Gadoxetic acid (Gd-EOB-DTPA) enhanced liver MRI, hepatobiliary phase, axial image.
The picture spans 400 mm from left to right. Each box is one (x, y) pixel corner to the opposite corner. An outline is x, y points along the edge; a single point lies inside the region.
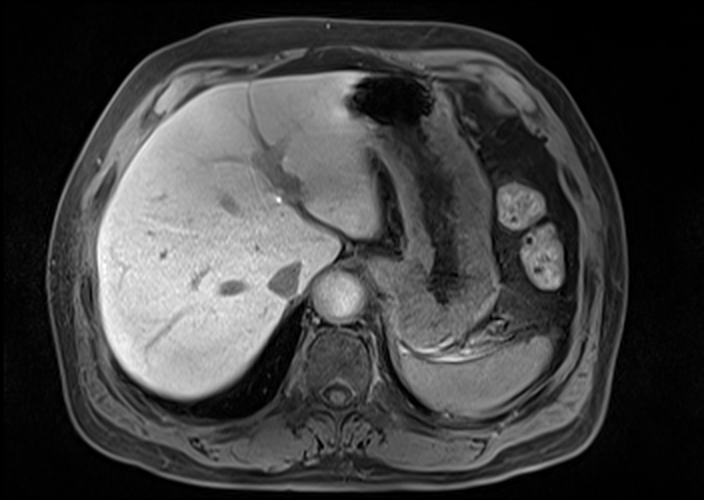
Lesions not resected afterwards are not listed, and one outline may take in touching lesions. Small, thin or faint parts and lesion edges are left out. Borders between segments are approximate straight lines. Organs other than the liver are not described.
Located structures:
- Segment I (caudate lobe): outline 292,216 301,216 331,230 341,242 337,255 311,276 301,293 298,293 300,266 286,263 282,251
- Segment III (left lateral section, inferior): outline 328,72 363,72 363,77 351,84 343,105 361,126 357,159 375,210 375,225 367,235 332,229 310,215 302,184 284,169 284,154 274,147 250,87 268,78
- Segment IV (left medial section): outline 226,84 249,84 273,144 273,147 265,143 261,146 255,163 281,201 297,214 291,216 285,228 283,245 154,135 154,130 184,104 206,90
- Segment VII (right posterior section, superior): outline 272,276 267,285 285,302 277,323 243,371 209,393 174,397 152,389 122,365 106,335 104,324 108,322
- Segment VIII (right anterior section, superior): outline 152,134 283,246 285,265 265,279 104,323 98,275 100,226 122,176